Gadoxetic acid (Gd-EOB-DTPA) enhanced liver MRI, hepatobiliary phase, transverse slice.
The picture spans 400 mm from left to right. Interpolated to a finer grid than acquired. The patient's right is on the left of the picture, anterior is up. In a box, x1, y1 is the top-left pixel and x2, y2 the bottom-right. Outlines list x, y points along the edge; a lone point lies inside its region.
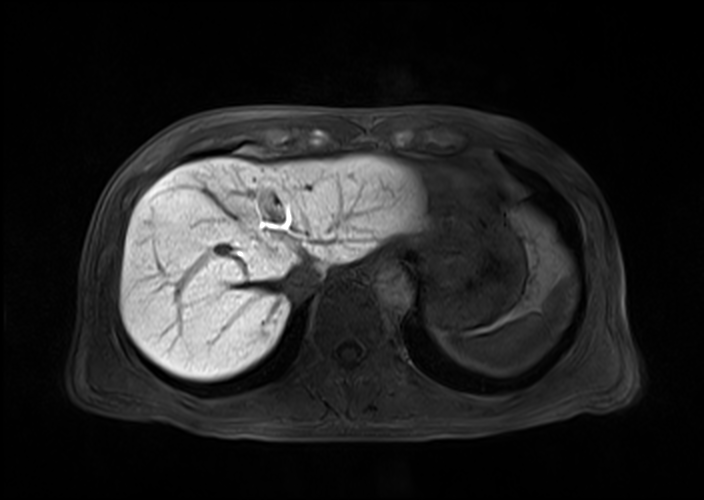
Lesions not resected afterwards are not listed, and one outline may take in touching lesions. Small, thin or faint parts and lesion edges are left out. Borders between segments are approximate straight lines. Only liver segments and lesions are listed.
Segment II lies at x1=284 y1=156 x2=423 y2=263. Segment IV lies at outline 204,158 285,162 301,230 299,263 282,257 174,173 174,170. Segment VII lies at x1=120 y1=284 x2=289 y2=379. Segment VIII is seen at outline 170,172 289,262 289,269 279,283 120,289 126,230 132,212 140,198.